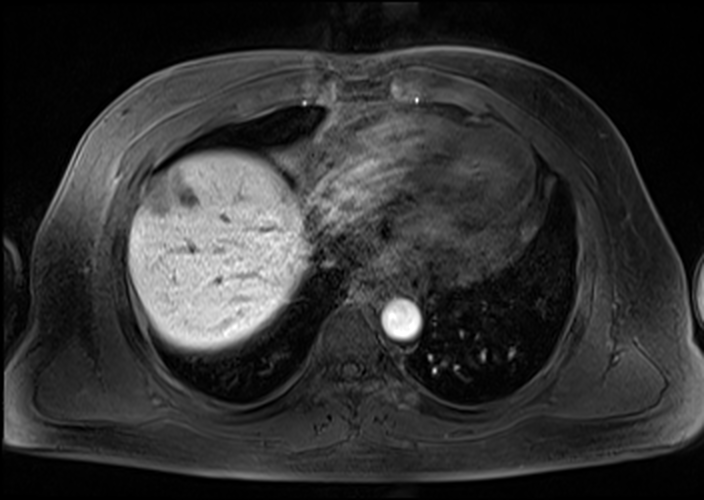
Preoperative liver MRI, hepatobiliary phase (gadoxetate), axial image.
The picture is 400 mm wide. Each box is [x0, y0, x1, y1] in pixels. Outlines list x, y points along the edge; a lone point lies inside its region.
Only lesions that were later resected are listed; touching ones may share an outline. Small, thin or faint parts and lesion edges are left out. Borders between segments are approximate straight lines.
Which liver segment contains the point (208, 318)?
S7.
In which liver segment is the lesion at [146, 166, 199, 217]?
S8.
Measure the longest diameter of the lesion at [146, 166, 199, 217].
About 31 mm.
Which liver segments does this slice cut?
S4, S7 and S8.
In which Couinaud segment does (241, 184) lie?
S4.